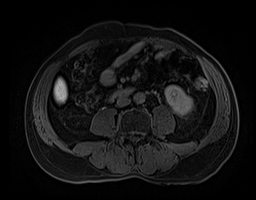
Gadoxetic acid (Gd-EOB-DTPA) enhanced liver MRI, hepatobiliary phase, transverse slice.
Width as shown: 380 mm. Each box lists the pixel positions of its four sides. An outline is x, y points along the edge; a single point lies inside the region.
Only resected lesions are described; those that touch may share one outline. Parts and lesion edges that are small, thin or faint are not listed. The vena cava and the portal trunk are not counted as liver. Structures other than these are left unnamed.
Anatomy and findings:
- Liver: outline (59, 79) (61, 79) (63, 81) (65, 86) (65, 98) (63, 100) (57, 99) (55, 93) (55, 86)
This slice passes through no resected lesion.